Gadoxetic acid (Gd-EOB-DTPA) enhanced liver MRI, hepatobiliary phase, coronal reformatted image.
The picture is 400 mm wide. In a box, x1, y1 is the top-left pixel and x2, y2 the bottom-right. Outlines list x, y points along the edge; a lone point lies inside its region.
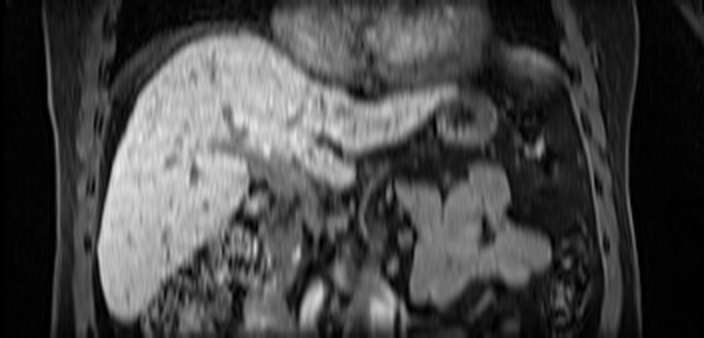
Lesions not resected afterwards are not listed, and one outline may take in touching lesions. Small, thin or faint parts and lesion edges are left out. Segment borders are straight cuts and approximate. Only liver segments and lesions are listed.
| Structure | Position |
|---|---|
| segment 1 | outline 297,137 312,137 315,148 330,148 341,164 348,164 355,170 353,183 327,184 325,179 313,179 306,168 300,167 300,159 292,152 |
| segment 2 | outline 446,85 457,85 459,93 452,99 437,99 426,116 312,114 326,104 326,96 320,90 342,90 357,106 364,106 367,100 392,100 395,95 410,95 413,90 444,90 |
| segment 3 | outline 321,116 424,116 425,120 406,136 399,136 396,142 388,142 386,147 377,147 374,152 343,152 324,131 318,131 |
| segment 4 | outline 284,58 325,96 325,104 311,112 319,117 317,131 297,136 294,142 282,141 284,122 294,114 |
| segment 5 | outline 123,137 280,137 283,143 293,143 291,152 237,154 247,159 249,183 243,186 247,194 231,212 231,225 213,231 167,276 145,310 130,321 117,321 110,315 96,252 112,159 |
| segment 8 | outline 237,32 252,32 283,58 285,88 291,91 289,104 293,112 289,120 283,122 284,136 124,136 140,91 160,72 173,53 186,48 189,42 196,42 199,37 234,37 |